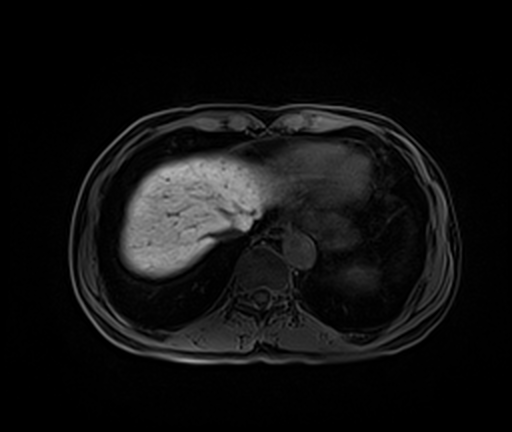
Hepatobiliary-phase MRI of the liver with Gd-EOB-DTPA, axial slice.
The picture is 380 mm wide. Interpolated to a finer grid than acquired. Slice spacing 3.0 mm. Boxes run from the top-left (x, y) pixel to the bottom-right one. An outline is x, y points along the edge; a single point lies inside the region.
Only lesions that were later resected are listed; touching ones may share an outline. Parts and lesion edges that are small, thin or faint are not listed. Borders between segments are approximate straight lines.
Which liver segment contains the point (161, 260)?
Segment 7.
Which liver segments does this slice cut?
Segments 2, 4, 7 and 8.
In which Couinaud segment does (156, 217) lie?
Segment 8.